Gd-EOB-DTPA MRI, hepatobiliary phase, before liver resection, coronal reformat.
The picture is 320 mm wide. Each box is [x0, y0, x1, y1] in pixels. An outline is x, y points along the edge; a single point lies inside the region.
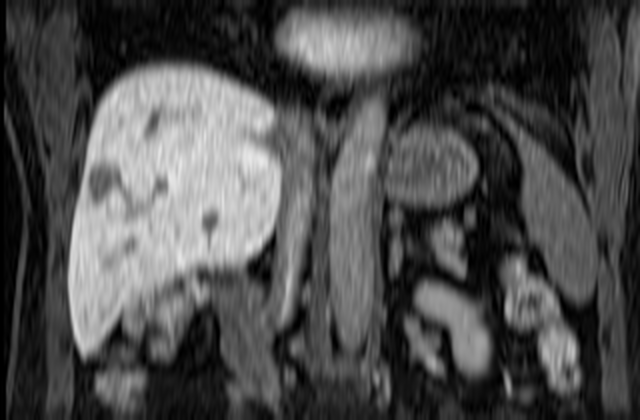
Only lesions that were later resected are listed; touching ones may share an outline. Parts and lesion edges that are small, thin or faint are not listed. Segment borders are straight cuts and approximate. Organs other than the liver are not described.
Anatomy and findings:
- S5: outline 76,210 275,210 275,222 259,250 241,258 238,265 187,265 160,286 151,286 128,307 121,307 91,355 81,356 68,292
- S8: outline 145,63 198,63 201,70 216,70 219,77 240,84 243,91 254,91 271,106 273,124 265,138 279,155 276,209 76,209 98,106 119,77 142,70
- Lesion: outline 101,140 109,141 107,152 114,154 119,162 125,187 119,190 118,195 109,197 108,209 83,209 88,169; in S8; 37 mm across on this slice